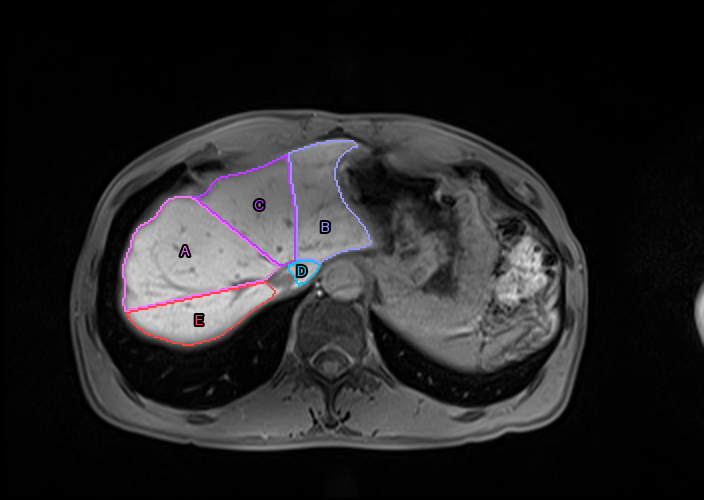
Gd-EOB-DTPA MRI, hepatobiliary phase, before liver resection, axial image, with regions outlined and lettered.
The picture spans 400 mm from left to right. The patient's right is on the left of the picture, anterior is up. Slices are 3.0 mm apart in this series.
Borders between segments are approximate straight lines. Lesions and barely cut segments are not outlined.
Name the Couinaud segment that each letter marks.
A: segment 8
B: segment 2
C: segment 4
D: segment 1
E: segment 7